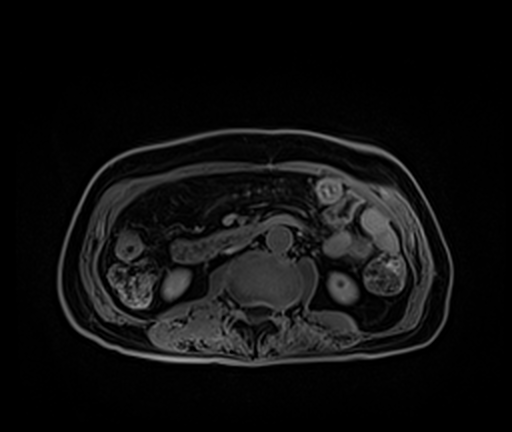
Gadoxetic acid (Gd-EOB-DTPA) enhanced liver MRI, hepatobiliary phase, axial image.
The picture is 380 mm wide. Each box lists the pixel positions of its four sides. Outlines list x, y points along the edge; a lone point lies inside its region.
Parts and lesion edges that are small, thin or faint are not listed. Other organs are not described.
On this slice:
- Right back muscle group (paraspinal): outline (210, 302) (221, 302) (225, 306) (231, 325) (247, 344) (247, 351) (164, 351) (150, 341) (150, 330) (170, 322) (185, 324) (194, 310)
- Left back muscle group (paraspinal): outline (296, 314) (303, 316) (312, 326) (319, 326) (330, 332) (355, 332) (359, 336) (359, 341) (351, 347) (333, 351) (276, 351) (278, 332) (282, 324) (287, 322) (291, 326)